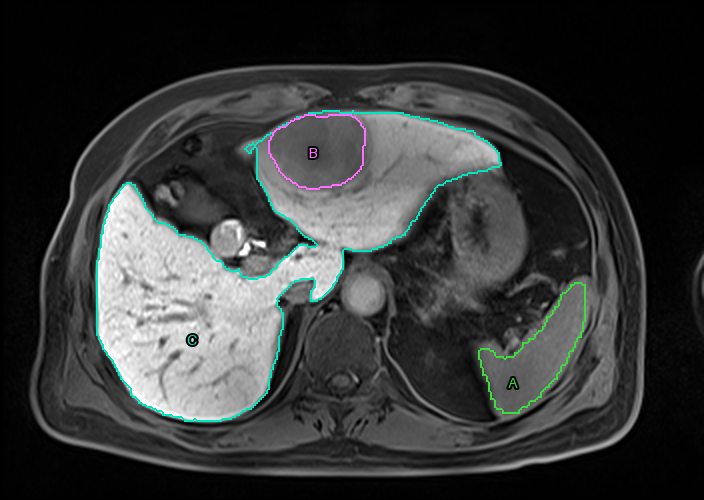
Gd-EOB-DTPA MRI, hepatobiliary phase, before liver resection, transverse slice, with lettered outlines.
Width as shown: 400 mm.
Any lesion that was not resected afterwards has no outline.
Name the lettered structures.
A: spleen
B: lesion (later resected)
C: liver